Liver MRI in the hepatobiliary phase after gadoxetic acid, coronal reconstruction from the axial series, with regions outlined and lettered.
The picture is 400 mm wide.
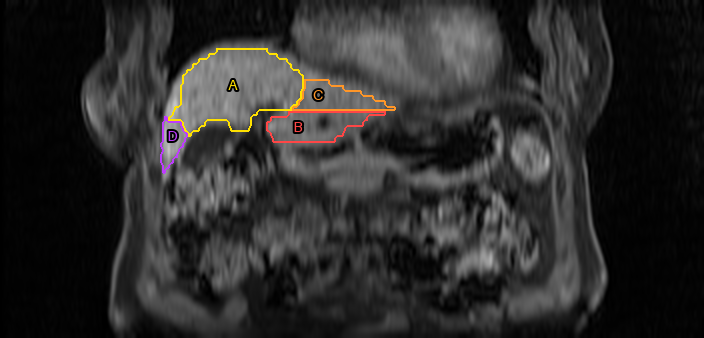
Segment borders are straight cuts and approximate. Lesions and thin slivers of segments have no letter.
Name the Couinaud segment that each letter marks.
A: S4
B: S3
C: S2
D: S5